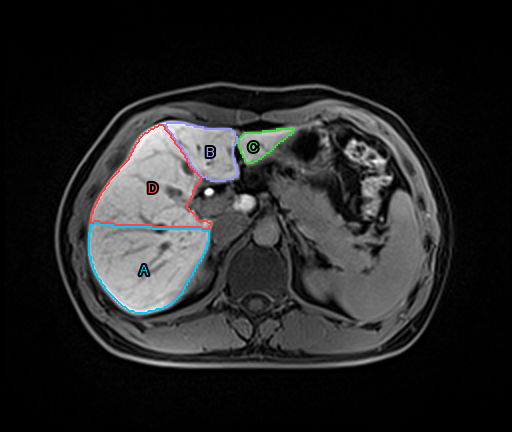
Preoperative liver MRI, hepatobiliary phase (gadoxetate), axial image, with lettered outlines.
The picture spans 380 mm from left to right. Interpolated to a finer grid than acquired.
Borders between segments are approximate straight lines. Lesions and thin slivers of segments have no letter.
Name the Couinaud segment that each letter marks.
A: Couinaud segment VI
B: Couinaud segment IV
C: Couinaud segment III
D: Couinaud segment V